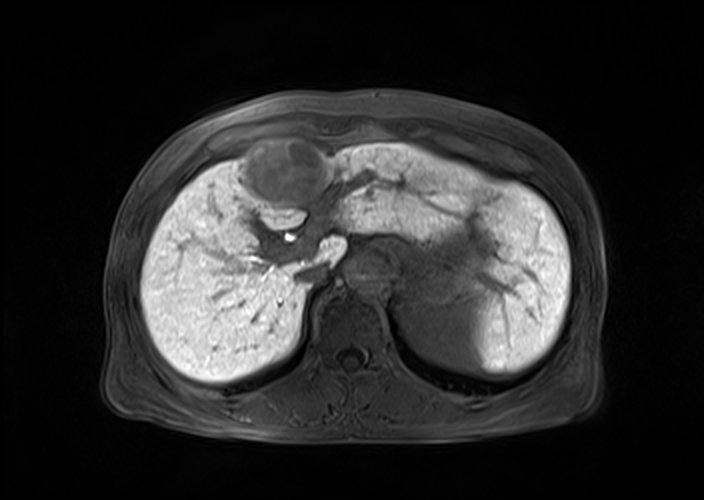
Gadoxetic acid (Gd-EOB-DTPA) enhanced liver MRI, hepatobiliary phase, transverse slice.
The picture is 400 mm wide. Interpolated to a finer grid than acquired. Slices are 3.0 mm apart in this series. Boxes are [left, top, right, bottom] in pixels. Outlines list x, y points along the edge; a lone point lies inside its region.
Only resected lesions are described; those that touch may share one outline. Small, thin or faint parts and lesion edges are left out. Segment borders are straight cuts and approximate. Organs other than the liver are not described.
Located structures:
- Segment I: [316, 234, 347, 263]
- Segment III: outline 358,144 423,148 527,186 551,208 571,273 559,333 539,359 515,373 478,361 476,280 494,240 477,213 433,239 346,231 336,221 346,184 334,179 334,156
- Segment IV: outline 270,138 299,138 311,142 335,162 331,183 319,197 301,206 307,215 295,227 220,163 239,160 244,152
- Segment V: outline 218,164 293,226 273,232 275,267 144,275 146,256 164,214 186,186
- Segment VI: [142, 268, 311, 379]
- Hepatic lesion: [234, 140, 329, 209]; in segment IV; 55 mm across on this slice; darker than the surrounding parenchyma